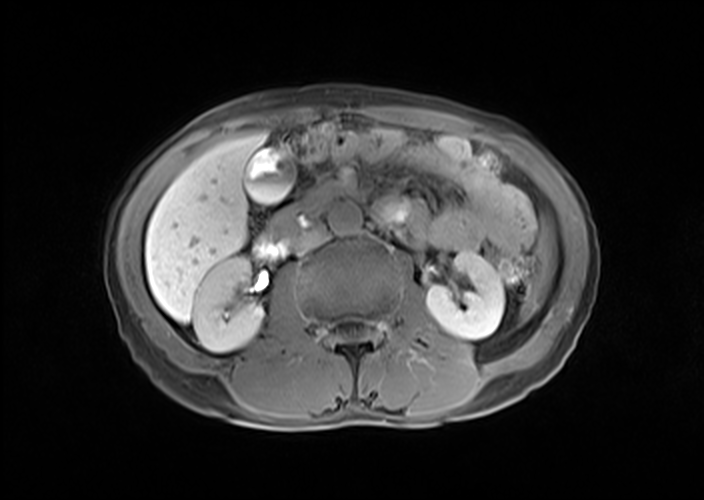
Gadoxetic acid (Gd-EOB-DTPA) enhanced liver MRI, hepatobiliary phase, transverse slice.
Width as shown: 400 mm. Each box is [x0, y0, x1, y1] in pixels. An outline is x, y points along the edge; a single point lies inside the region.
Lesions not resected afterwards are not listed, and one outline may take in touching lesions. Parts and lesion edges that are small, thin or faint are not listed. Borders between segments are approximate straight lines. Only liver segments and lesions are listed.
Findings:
- Segment 5: [146, 138, 255, 275]
- Segment 6: outline 220,256 225,257 218,259 203,274 203,279 191,292 189,323 178,321 169,311 166,311 166,308 158,301 156,294 152,293 150,278 148,277 150,274 197,264